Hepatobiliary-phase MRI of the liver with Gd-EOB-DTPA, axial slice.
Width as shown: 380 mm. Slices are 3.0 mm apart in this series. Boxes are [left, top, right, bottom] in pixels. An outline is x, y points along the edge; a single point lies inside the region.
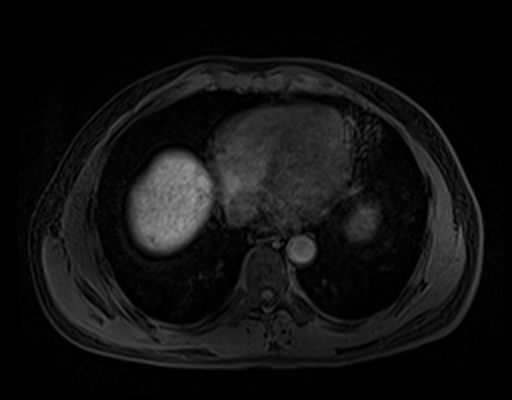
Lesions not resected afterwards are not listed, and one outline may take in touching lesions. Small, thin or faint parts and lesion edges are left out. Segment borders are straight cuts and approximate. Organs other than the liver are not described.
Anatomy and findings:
- Segment 4: outline 166,154 183,154 199,166 209,182 205,199 183,183 176,181 167,173 154,167 156,162
- Segment 7: outline 194,226 195,229 191,232 191,235 185,241 182,241 179,245 176,245 171,249 156,249 146,243 150,240 167,236 168,234 179,232 184,228 193,228
- Segment 8: outline 152,168 157,168 201,196 205,200 205,215 193,227 184,227 179,231 144,241 138,237 134,229 132,196 138,184
No resected lesion lies on this slice.